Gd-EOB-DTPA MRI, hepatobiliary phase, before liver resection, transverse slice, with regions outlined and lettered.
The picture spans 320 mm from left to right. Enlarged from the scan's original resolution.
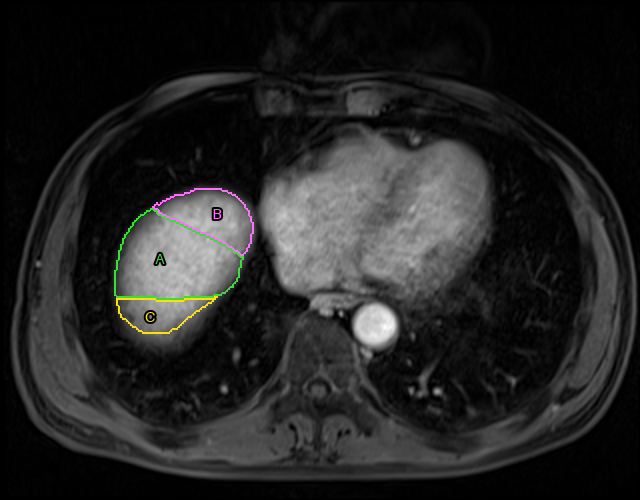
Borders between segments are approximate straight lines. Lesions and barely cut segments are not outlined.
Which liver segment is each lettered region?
A: S8
B: S4
C: S7